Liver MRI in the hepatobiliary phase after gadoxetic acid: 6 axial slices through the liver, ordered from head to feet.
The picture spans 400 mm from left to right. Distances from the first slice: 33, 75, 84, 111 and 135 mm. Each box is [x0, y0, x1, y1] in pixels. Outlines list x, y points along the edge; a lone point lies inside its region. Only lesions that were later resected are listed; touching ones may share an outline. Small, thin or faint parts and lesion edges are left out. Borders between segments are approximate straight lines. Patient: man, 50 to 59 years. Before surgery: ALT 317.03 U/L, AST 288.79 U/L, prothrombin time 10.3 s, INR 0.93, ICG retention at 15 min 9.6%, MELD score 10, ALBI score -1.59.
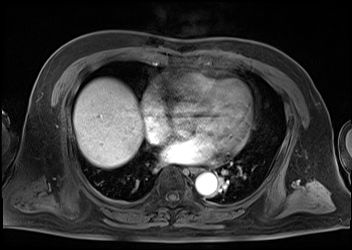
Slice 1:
Shows S4, S7 and S8.
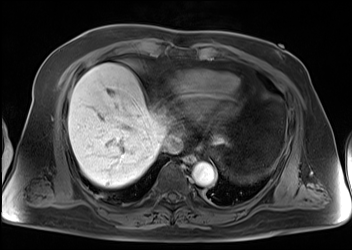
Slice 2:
Shows S4, S7 and S8.
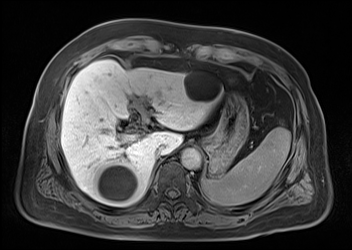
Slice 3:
Shows S1, S2, S4, S7 and S8. Liver lesion at [183, 70, 221, 102], located in S2, 46 mm across on this slice, hypointense to the surrounding liver.
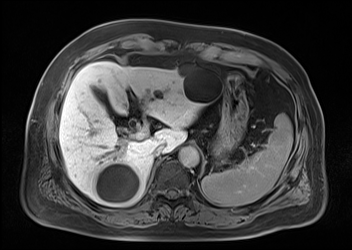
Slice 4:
Shows S1, S2, S4, S5 and S6. Liver lesion at [178, 62, 222, 103], located in S2, longest diameter 58 mm here, hypointense to the surrounding liver.
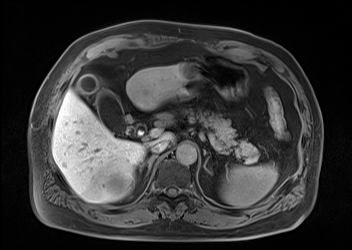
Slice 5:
Shows S1, S3, S5 and S6. Liver lesion at [179, 62, 202, 95], located in S3, 42 mm across on this slice, hypointense to the surrounding liver.
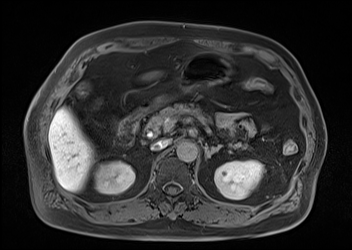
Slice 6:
Shows S5 and S6.
Overall: liver lesion in S2 and S3, up to 58 mm across; later resected. Pathology after resection: hepatic cyst.
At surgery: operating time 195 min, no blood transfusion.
No post-hepatectomy liver failure of grade B or C was recorded.